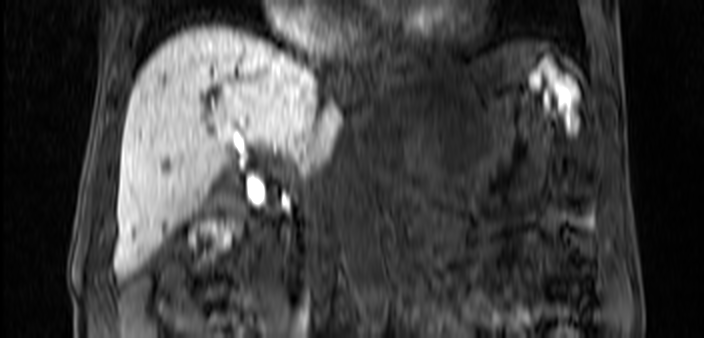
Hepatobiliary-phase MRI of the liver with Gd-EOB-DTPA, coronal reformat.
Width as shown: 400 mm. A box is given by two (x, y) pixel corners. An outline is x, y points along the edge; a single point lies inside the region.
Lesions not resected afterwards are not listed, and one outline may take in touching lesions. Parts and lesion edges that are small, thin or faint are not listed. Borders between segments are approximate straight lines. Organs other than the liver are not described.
Segment I occupies outline (313, 106) (317, 111) (336, 106) (341, 117) (333, 157) (321, 170) (320, 179) (307, 179) (296, 167) (302, 159) (290, 157) (286, 151) (308, 130) (308, 112). Segment II lies at outline (374, 85) (431, 85) (433, 90) (448, 90) (451, 95) (470, 95) (481, 107) (483, 125) (493, 133) (491, 151) (487, 157) (356, 157) (350, 149) (358, 143) (348, 133) (360, 125) (358, 112) (374, 98) (368, 93). Segment III occupies outline (351, 158) (492, 158) (493, 162) (485, 163) (476, 173) (471, 173) (468, 184) (449, 184) (446, 189) (439, 189) (434, 200) (379, 200) (382, 191) (376, 184) (366, 183) (372, 178) (368, 172) (372, 165) (351, 163). Segment IV: outline (310, 69) (311, 77) (315, 85) (315, 105) (313, 105) (307, 112) (307, 120) (309, 121) (309, 125) (303, 135) (300, 136) (302, 130) (302, 122) (300, 120) (302, 91) (306, 88) (306, 85) (310, 83). Segment V lies at outline (119, 169) (227, 169) (227, 172) (220, 179) (211, 180) (213, 194) (199, 215) (188, 216) (176, 231) (161, 237) (143, 267) (118, 283) (112, 260) (118, 230). Segment VIII occupies outline (195, 21) (246, 26) (272, 42) (277, 53) (309, 69) (309, 83) (301, 91) (301, 130) (282, 163) (120, 168) (124, 107) (138, 70) (165, 37). The hepatic lesion is seen at outline (394, 85) (431, 85) (476, 100) (483, 125) (493, 133) (491, 151) (479, 154) (483, 167) (468, 179) (421, 194) (402, 194) (396, 184) (379, 179) (360, 157) (360, 112) (376, 106), located in segment II, partly also segment III, measuring 78 mm on this slice.